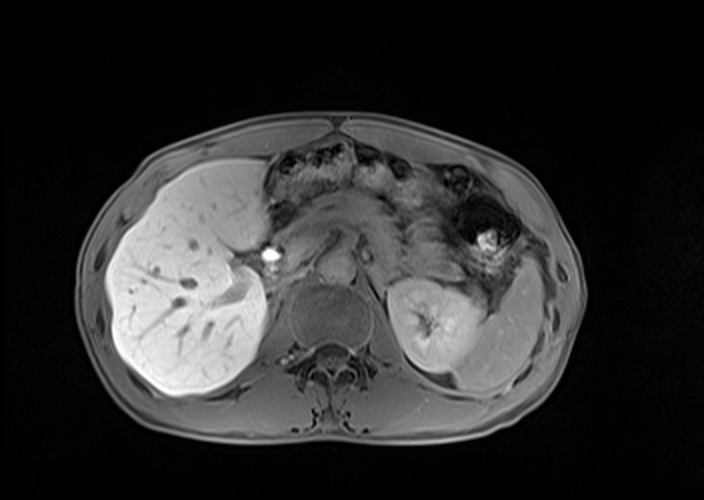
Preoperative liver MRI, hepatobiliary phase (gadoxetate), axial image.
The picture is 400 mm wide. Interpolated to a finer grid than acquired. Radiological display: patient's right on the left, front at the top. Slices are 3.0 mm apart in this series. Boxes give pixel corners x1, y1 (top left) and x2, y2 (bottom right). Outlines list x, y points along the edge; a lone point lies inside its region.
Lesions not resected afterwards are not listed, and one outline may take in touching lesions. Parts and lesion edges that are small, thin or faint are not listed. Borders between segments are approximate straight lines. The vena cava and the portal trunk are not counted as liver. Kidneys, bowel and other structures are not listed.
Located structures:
- Liver: x1=106 y1=160 x2=265 y2=395
- Spleen: outline 528,260 535,260 537,279 541,280 541,309 537,310 533,339 501,381 488,383 487,387 470,387 464,381 464,366 476,353 490,316 498,313 506,292 512,289 514,276
- Right paraspinal musculature: x1=192 y1=372 x2=327 y2=433
- Left paraspinal musculature: x1=336 y1=374 x2=481 y2=431
No resected lesion lies on this slice.